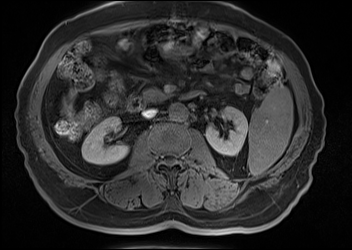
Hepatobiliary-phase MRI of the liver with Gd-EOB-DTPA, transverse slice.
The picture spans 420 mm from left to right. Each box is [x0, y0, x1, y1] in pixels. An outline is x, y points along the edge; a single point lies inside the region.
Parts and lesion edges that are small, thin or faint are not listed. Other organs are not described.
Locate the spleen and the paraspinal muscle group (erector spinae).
The spleen occupies [249, 88, 291, 171]. The right paraspinal muscle group (erector spinae) occupies [105, 172, 166, 208]. The left paraspinal muscle group (erector spinae) lies at [178, 170, 238, 210].